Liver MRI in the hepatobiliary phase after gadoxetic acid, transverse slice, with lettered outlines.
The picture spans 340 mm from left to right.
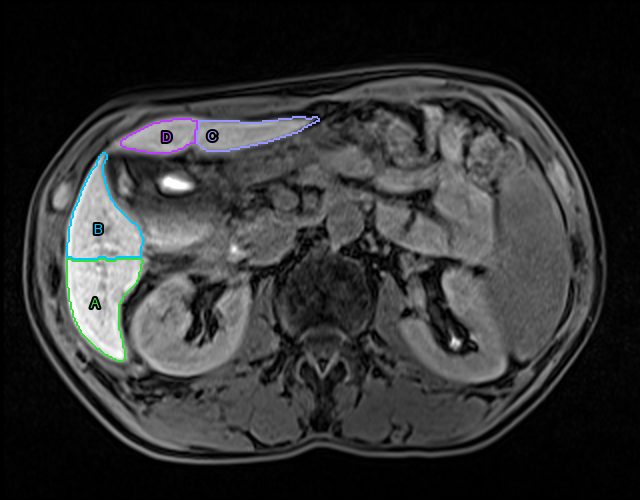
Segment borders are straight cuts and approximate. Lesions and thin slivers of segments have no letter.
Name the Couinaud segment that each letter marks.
A: segment VI
B: segment V
C: segment III
D: segment IV